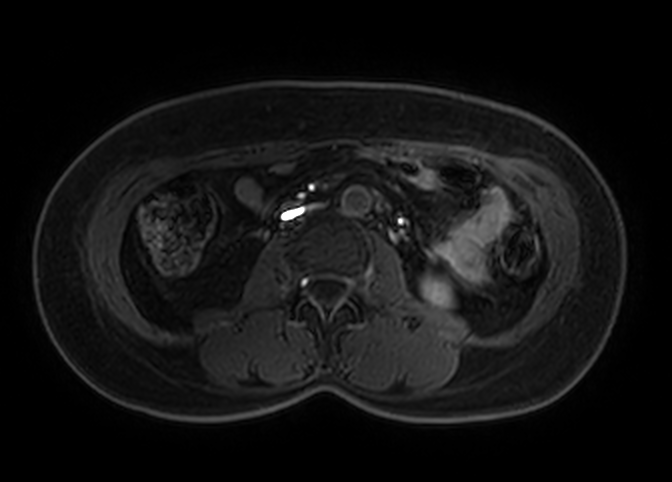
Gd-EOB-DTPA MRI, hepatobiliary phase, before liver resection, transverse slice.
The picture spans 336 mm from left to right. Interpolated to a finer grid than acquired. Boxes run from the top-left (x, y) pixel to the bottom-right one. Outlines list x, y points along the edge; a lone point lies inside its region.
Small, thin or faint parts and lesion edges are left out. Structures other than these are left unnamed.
Findings:
- Right back muscle group (paraspinal): (198, 312) to (315, 383)
- Left back muscle group (paraspinal): (342, 316) to (459, 389)